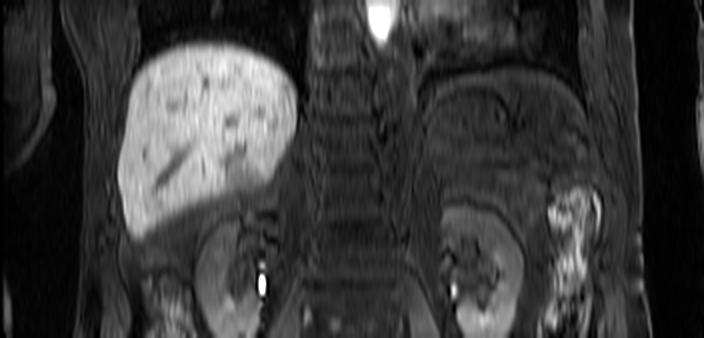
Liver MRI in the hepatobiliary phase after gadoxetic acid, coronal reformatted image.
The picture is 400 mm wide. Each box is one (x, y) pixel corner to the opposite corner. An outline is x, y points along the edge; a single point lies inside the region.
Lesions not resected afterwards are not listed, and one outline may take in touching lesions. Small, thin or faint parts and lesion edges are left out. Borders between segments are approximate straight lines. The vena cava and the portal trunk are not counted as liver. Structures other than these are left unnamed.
Findings:
- Liver: outline 185,42 228,42 231,48 245,48 247,53 274,63 289,80 295,96 293,135 259,194 231,194 228,200 183,205 172,216 147,226 137,242 124,215 118,183 130,96 138,75 153,58 170,48 182,48
This slice passes through no resected lesion.